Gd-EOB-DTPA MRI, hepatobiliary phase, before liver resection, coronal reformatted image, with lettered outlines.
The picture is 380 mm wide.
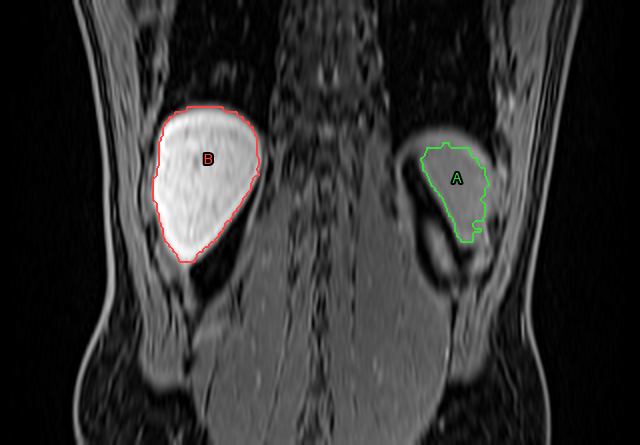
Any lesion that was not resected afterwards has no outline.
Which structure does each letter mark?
A: spleen
B: liver